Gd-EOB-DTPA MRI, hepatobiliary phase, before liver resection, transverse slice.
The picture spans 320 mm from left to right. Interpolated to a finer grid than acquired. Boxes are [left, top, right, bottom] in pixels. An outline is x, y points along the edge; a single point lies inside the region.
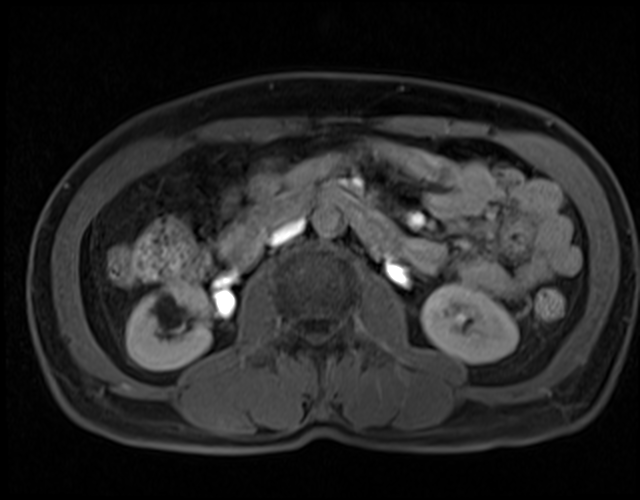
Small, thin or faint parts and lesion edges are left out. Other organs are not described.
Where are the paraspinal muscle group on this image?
The right paraspinal muscle group lies at outline 280,354 288,362 303,356 317,372 315,397 305,406 305,419 297,429 278,433 260,425 253,433 226,433 196,425 182,413 182,392 202,378 234,366 277,372 276,358. Left paraspinal muscle group: outline 354,352 362,362 369,364 376,358 385,358 412,376 443,382 455,396 451,411 445,419 425,429 406,429 393,421 356,427 328,387 330,370.